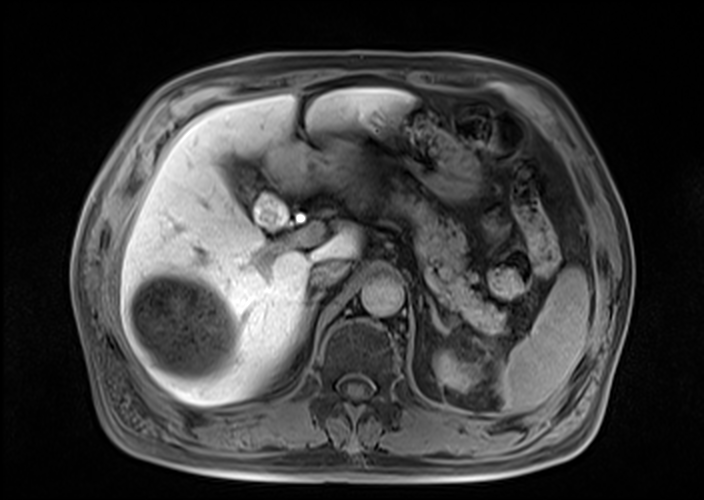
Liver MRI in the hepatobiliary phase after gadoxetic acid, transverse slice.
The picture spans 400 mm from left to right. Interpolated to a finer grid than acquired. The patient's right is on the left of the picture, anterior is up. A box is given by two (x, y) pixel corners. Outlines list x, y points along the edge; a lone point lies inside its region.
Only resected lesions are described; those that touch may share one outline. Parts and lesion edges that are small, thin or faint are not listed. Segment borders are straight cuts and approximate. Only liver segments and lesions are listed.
Couinaud segment I is seen at outline (350, 224) (361, 228) (361, 253) (355, 257) (330, 257) (310, 265) (308, 254) (329, 242) (344, 226). Couinaud segment III lies at (306, 88)-(411, 129). Couinaud segment IV: outline (274, 96) (291, 96) (295, 100) (289, 141) (305, 154) (303, 173) (295, 183) (288, 183) (276, 175) (263, 153) (224, 151) (200, 121) (212, 110). Couinaud segment V: outline (198, 120) (225, 152) (217, 156) (217, 169) (229, 195) (261, 232) (264, 242) (279, 244) (309, 260) (305, 281) (122, 281) (126, 248) (146, 196) (170, 150). Couinaud segment VI is seen at (120, 282)-(305, 407). The liver lesion lies at (128, 270)-(239, 383), lying in Couinaud segment VI, 73 mm across on this slice, hypointense relative to the liver.